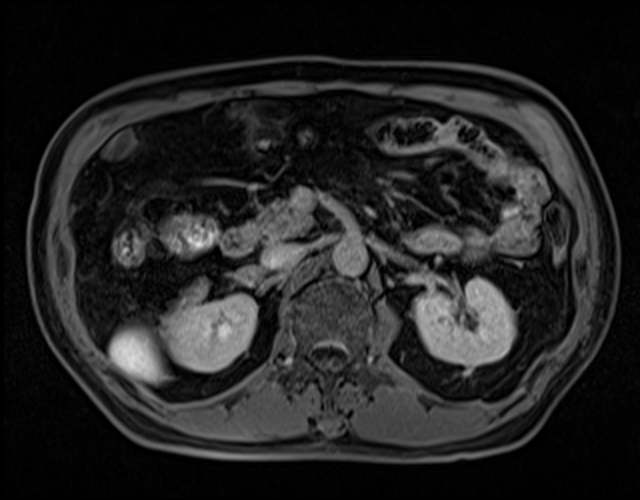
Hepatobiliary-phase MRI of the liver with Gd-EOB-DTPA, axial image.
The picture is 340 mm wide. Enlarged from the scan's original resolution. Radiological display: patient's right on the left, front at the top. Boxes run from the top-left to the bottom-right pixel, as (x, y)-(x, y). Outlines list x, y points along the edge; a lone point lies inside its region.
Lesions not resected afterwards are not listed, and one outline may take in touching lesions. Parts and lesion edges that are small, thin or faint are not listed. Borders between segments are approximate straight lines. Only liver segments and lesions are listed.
{"segment VI": "outline (136, 322) (149, 328) (157, 346) (161, 364) (161, 377) (157, 381) (140, 379) (124, 371) (108, 351) (110, 336)"}
No resected lesion lies on this slice.